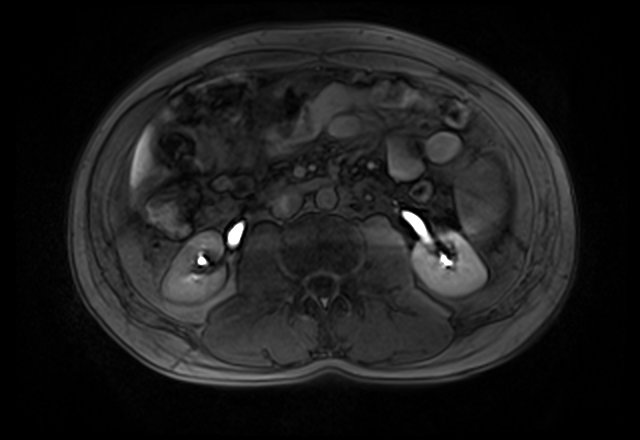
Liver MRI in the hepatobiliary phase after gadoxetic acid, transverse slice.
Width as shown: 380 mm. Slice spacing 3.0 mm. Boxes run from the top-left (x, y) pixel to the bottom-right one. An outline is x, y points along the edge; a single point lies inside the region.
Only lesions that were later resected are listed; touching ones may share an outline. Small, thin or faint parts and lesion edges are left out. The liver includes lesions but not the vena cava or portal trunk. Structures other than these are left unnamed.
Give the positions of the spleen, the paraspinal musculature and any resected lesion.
The spleen is seen at outline 482,156 497,158 505,174 505,211 489,233 479,239 468,239 460,227 456,209 456,178. The right paraspinal musculature occupies outline 284,310 293,310 296,316 317,322 319,349 313,352 305,365 234,365 233,361 216,357 204,345 204,332 218,320 263,318. The left paraspinal musculature occupies outline 366,302 377,302 378,306 409,314 424,322 449,326 453,328 453,339 449,347 425,359 354,359 336,339 334,326 336,320 347,316 348,312 365,312.
No lesion that was later resected is cut by this slice.